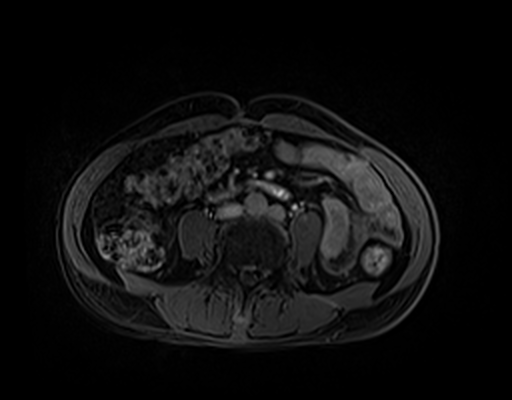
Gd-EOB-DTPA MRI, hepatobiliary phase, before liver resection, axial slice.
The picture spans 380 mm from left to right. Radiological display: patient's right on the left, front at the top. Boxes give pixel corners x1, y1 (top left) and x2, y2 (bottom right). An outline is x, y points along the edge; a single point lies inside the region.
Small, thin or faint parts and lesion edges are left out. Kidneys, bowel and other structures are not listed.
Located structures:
- Right paraspinal muscle group: outline 184,288 203,288 207,294 208,306 220,290 227,290 231,302 231,331 216,333 183,327 174,329 168,325 156,309 156,300
- Left paraspinal muscle group: outline 298,294 331,302 335,308 335,319 329,325 309,333 250,333 250,324 256,317 256,302 259,302 260,298 281,296 283,303 279,313 285,314